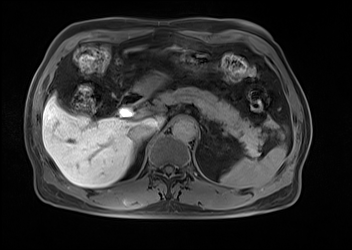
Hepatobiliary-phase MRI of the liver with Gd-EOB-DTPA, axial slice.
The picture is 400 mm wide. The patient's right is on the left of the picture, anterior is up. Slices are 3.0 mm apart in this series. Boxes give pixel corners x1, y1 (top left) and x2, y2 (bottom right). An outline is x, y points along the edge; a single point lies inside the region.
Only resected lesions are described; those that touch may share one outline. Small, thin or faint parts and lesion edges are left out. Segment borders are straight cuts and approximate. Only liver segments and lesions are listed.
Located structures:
- S1: (152, 122)
- S5: x1=42 y1=92 x2=132 y2=155
- S6: outline 127,144 133,145 132,161 125,173 106,187 90,188 72,183 61,172 52,157 54,155 58,156
No lesion that was later resected is cut by this slice.